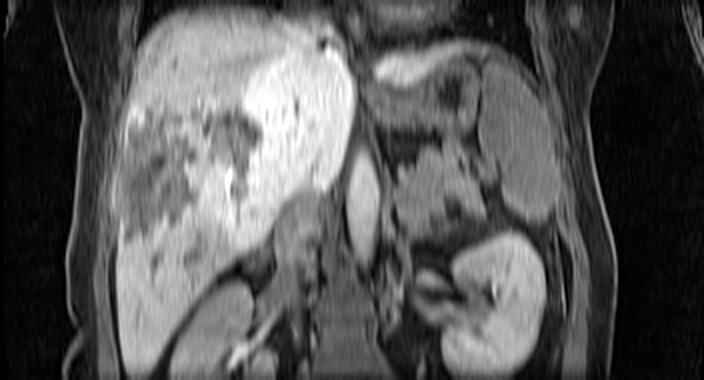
Preoperative liver MRI, hepatobiliary phase (gadoxetate), coronal reformat.
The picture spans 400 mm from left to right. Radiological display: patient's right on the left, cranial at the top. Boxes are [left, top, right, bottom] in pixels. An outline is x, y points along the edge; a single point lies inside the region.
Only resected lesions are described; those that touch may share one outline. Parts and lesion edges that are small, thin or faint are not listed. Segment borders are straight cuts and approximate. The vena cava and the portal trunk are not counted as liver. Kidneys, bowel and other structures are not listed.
{"liver": "outline 191,5 246,5 249,11 280,16 299,32 314,32 319,53 343,54 357,85 355,114 341,172 325,193 303,189 294,200 284,200 269,236 217,275 165,344 153,373 132,379 120,346 120,233 110,188 120,162 120,117 130,98 140,43 165,16 and outline 389,53 458,53 459,56 443,57 433,64 434,73 425,73 419,83 411,83 408,89 397,89 386,78 376,77 380,59", "spleen": "outline 489,63 504,63 522,84 527,85 547,133 555,183 547,196 549,204 543,215 517,210 512,201 506,199 504,164 496,149 484,141 484,133 478,130 484,109 484,69", "lesion 1": "outline 153,100 179,112 183,141 195,149 185,175 187,188 195,191 195,209 177,223 182,231 169,226 146,247 127,247 114,209 124,167 120,149 128,141 126,117 134,106 150,106; located in segment V with extension into segment VIII; measuring 86 mm on this slice; hypointense relative to the liver", "lesion 2": "outline 209,111 244,111 247,120 261,128 267,146 259,149 252,163 245,164 248,173 229,173 222,167 228,154 206,146 210,133 202,130 206,125 202,117; located in segment VIII; 42 mm across on this slice; darker than the surrounding parenchyma"}